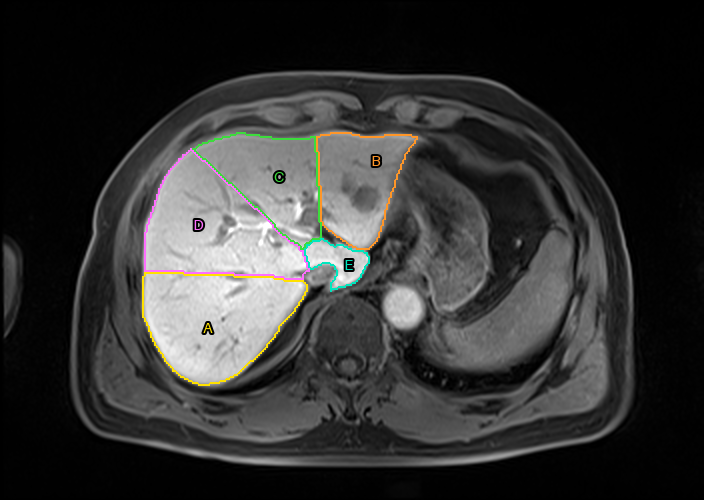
Gadoxetic acid (Gd-EOB-DTPA) enhanced liver MRI, hepatobiliary phase, axial image, with regions outlined and lettered.
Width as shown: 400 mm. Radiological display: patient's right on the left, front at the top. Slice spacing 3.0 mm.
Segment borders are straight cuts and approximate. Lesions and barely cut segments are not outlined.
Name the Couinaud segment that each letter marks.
A: segment 7
B: segment 2
C: segment 4
D: segment 8
E: segment 1